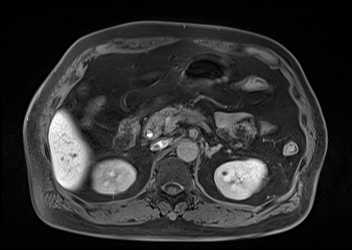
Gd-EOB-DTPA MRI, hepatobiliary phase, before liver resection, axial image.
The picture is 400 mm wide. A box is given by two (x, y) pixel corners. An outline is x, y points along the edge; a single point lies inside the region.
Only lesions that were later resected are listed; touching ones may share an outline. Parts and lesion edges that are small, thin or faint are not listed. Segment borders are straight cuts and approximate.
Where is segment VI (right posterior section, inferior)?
Outline (50, 148) (86, 148) (88, 150) (88, 164) (81, 185) (75, 189) (67, 189) (57, 181) (53, 172).
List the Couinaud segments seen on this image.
Segments V and VI.
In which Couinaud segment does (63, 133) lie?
Segment V (right anterior section, inferior).
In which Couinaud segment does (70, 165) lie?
Segment VI (right posterior section, inferior).
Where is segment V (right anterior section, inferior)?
Outline (61, 106) (65, 108) (72, 117) (86, 147) (50, 147) (49, 127) (56, 111).